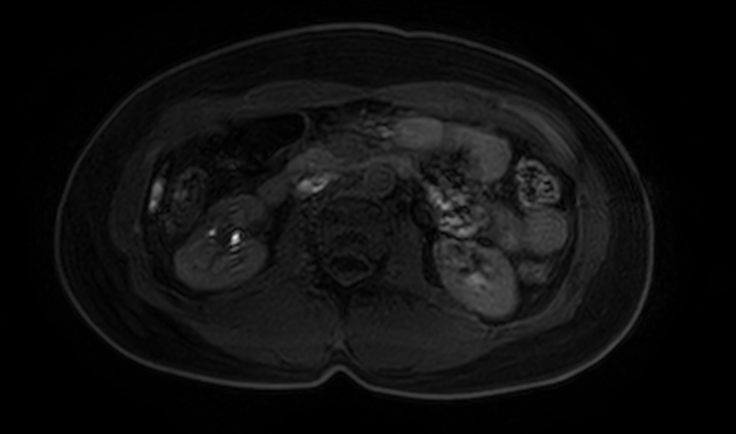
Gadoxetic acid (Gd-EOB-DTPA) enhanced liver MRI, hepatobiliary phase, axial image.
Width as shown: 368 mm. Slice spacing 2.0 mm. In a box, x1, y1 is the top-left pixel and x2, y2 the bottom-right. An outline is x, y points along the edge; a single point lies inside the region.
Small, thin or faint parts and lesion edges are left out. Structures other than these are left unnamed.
The right paraspinal musculature is seen at x1=206 y1=286 x2=339 y2=365. Left paraspinal musculature: x1=350 y1=300 x2=487 y2=367.